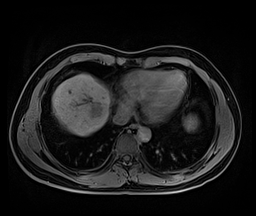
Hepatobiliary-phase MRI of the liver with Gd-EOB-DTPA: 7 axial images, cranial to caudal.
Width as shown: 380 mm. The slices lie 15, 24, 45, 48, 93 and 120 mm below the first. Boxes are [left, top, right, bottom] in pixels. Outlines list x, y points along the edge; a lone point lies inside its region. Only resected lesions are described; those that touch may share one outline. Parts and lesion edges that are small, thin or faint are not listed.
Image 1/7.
Shows the liver. Liver lesion 1 at [90, 101, 102, 118], longest diameter 27 mm here, hypointense to the surrounding liver.
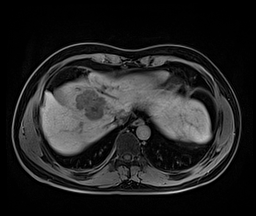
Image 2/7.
Shows the liver. Liver lesion 1 at [75, 90, 105, 119], 51 mm across on this slice, hypointense to the surrounding liver.
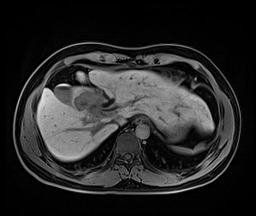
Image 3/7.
Shows the liver. Liver lesion 1 at [74, 92, 100, 115], longest diameter 45 mm here, hypointense relative to the liver.
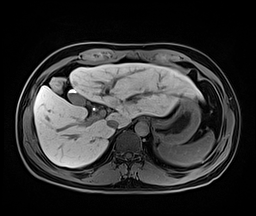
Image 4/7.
Shows the liver. Liver lesion 2 at [72, 81, 77, 84], measuring 9 mm on this slice.
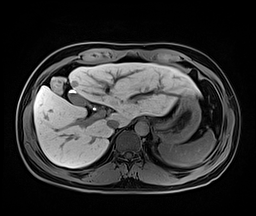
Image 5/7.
Shows the liver. Liver lesion 2 at [71, 80, 78, 87], measuring 12 mm on this slice.
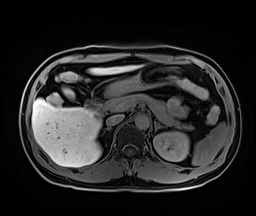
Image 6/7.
Shows the liver.
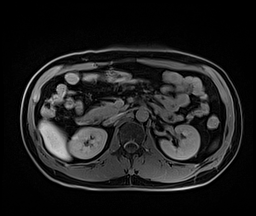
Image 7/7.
Shows the liver.
Summary: liver lesion 1, up to 51 mm across; liver lesion 2, up to 12 mm across; later resected.